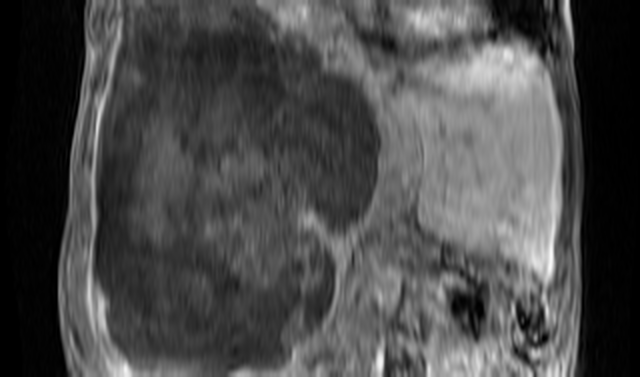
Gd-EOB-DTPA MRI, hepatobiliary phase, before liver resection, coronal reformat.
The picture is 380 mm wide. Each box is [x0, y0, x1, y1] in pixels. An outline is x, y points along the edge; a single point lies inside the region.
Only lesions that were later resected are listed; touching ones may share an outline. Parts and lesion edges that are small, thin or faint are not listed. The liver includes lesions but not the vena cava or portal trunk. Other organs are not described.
{"liver": "[86, 0, 565, 376]", "lesion": "[90, 0, 405, 376]; longest diameter 248 mm here; hypointense to the surrounding liver"}